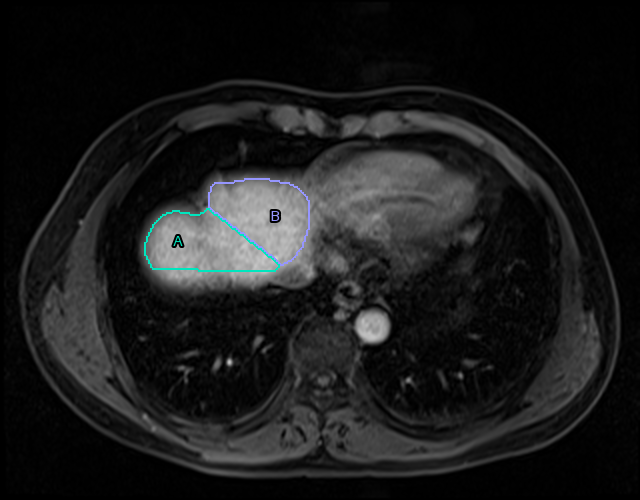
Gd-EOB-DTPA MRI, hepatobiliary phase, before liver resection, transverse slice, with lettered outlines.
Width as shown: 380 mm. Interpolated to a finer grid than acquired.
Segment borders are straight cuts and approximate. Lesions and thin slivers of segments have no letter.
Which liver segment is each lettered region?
A: segment 8
B: segment 4